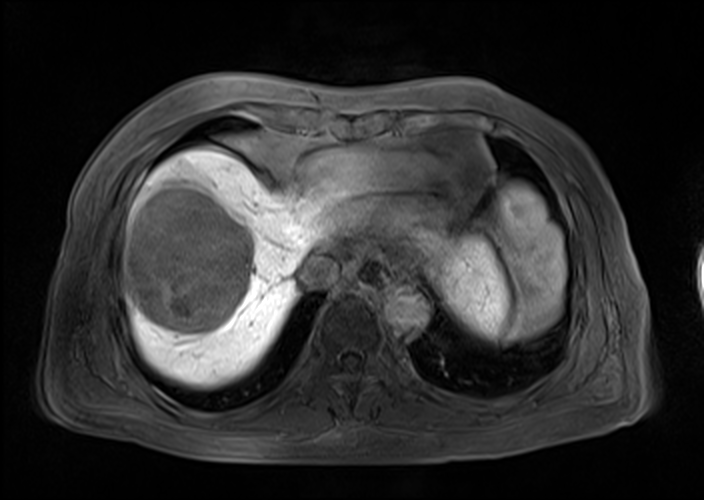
Preoperative liver MRI, hepatobiliary phase (gadoxetate), axial slice.
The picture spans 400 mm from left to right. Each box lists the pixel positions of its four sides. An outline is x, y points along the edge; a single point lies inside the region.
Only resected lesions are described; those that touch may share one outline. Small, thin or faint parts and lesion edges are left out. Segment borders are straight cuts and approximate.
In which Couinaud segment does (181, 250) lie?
Couinaud segment VIII.
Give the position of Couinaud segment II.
Outline (418, 228) (429, 230) (440, 240) (453, 242) (464, 236) (475, 236) (491, 246) (509, 286) (507, 317) (497, 333) (478, 337) (460, 323) (460, 318) (430, 281) (430, 260) (424, 248) (412, 239).
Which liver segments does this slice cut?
Couinaud segments II, IV, VII and VIII.
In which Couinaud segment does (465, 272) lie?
Couinaud segment II.
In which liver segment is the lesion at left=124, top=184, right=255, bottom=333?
Couinaud segment VIII with extension into Couinaud segment VII.
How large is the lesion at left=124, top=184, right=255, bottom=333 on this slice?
About 88 mm.
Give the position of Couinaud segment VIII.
Outline (154, 172) (299, 252) (301, 259) (291, 279) (130, 321) (124, 291) (126, 224) (134, 200).
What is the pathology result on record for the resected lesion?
Hepatocellular carcinoma.